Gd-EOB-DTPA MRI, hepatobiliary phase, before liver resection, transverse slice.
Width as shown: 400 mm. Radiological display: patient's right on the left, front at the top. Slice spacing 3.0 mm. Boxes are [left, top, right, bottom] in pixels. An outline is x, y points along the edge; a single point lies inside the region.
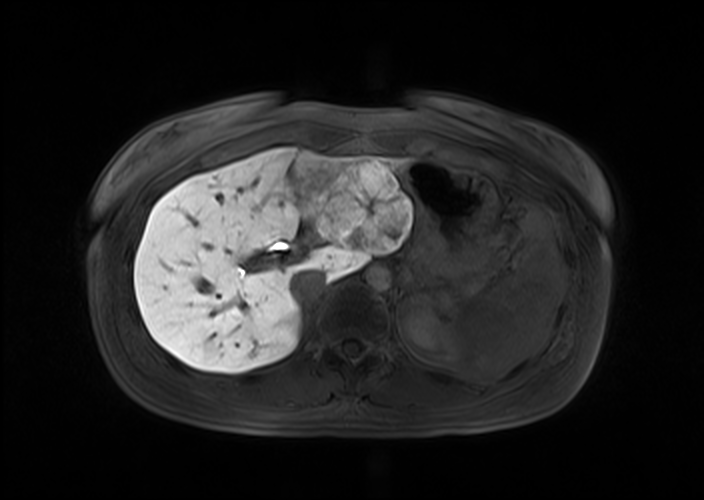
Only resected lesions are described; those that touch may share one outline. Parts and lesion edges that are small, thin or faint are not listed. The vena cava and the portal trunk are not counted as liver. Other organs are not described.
Liver: outline 268,148 413,158 395,172 413,198 413,231 395,253 370,255 331,281 325,271 300,269 316,248 332,245 311,215 291,241 276,237 242,255 237,265 246,274 291,270 289,291 301,308 297,347 243,373 202,371 146,329 134,291 136,252 164,194. The spleen lies at outline 530,216 545,218 555,248 555,273 559,274 547,337 519,363 484,375 476,371 472,350 458,328 476,317 496,288 512,281 522,258 528,255. The liver lesion occupies outline 370,162 387,166 397,176 401,189 413,198 413,231 409,239 387,257 374,257 353,247 344,249 324,239 314,219 312,206 324,190 331,188 348,168, 59 mm across on this slice.